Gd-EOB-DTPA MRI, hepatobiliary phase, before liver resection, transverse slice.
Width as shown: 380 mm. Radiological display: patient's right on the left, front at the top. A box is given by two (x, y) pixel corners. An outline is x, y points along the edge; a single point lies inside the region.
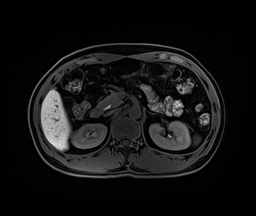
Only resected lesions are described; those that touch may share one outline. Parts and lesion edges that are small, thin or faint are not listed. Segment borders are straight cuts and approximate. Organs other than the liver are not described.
Couinaud segment V: outline (51, 90) (53, 90) (57, 93) (64, 117) (42, 116) (43, 100) (47, 93). Couinaud segment VI is seen at outline (42, 117) (65, 117) (68, 126) (68, 146) (66, 149) (57, 149) (45, 136) (45, 133) (42, 128).
This slice passes through no resected lesion.